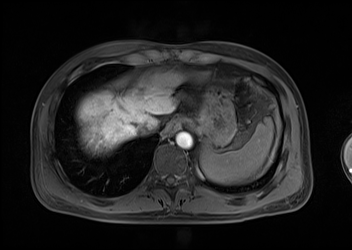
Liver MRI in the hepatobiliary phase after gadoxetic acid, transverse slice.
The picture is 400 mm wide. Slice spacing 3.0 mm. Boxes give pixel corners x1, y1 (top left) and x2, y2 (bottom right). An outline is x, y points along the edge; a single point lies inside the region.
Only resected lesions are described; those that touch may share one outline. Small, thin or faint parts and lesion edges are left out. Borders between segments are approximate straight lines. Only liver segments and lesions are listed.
Segment I occupies outline 148,116 152,116 154,118 155,118 157,120 157,125 148,125 148,122 147,121 147,117. Segment II lies at outline 163,73 172,73 180,78 180,82 173,88 170,94 175,108 168,113 150,113 146,117 143,93 146,91 146,86 152,77. Segment IV occupies outline 136,91 142,92 143,95 144,112 146,118 145,122 138,122 138,120 113,97 123,98. Segment VII: outline 130,134 136,135 134,138 116,146 113,150 110,150 105,153 95,153 88,146 90,140 93,138. Segment VIII: outline 100,93 108,93 137,120 131,121 134,133 101,137 93,137 85,133 82,125 79,122 79,108 90,96.